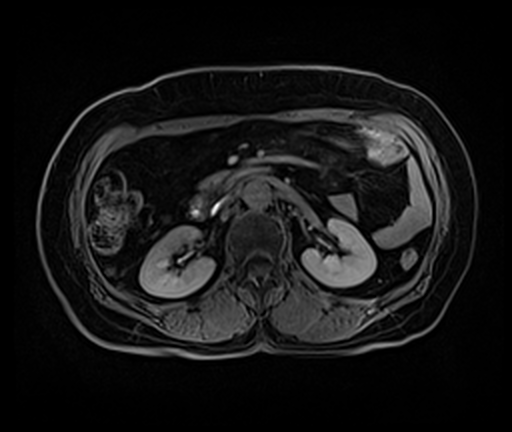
Gd-EOB-DTPA MRI, hepatobiliary phase, before liver resection, axial image.
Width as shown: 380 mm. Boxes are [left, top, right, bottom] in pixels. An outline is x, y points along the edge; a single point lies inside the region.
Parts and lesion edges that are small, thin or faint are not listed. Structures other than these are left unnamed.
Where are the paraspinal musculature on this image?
The right paraspinal musculature is seen at outline 238,290 253,298 253,307 246,303 243,310 247,320 243,333 221,341 198,341 178,337 162,325 168,312 195,314 200,302 220,292 241,302. The left paraspinal musculature occupies outline 294,286 321,300 326,310 357,306 365,308 365,317 347,333 323,341 300,339 297,335 284,333 272,321 272,306 266,307 264,298 272,290 281,288 281,303 285,306 288,290.